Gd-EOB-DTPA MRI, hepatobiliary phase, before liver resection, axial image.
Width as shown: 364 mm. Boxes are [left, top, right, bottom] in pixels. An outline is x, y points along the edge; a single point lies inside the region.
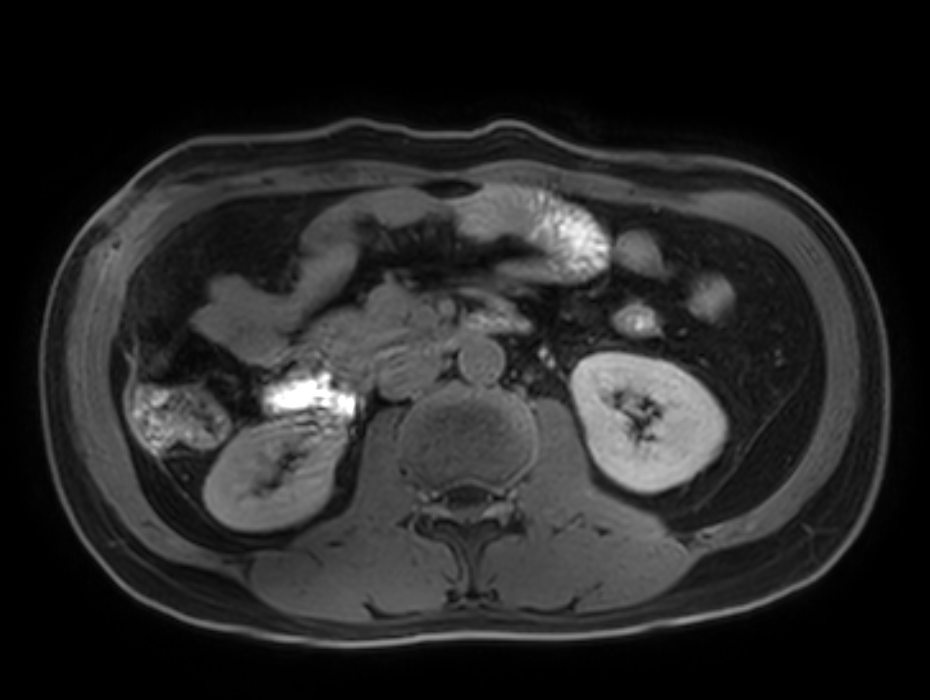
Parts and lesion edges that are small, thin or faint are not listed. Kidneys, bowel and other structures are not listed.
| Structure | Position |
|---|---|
| right paraspinal muscle group (erector spinae) | [250, 519, 456, 621] |
| left paraspinal muscle group (erector spinae) | [478, 518, 688, 609] |